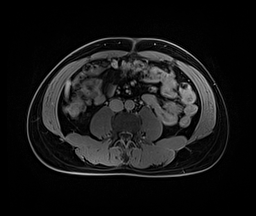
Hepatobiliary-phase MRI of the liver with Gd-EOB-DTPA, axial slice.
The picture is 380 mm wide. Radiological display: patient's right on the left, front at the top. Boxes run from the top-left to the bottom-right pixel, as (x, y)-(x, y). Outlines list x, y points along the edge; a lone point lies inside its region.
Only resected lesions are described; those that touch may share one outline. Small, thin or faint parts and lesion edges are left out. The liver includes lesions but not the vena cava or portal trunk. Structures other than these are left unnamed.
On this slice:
- Right paraspinal musculature: outline (105, 141) (110, 141) (107, 144) (109, 148) (115, 147) (119, 151) (120, 155) (116, 158) (120, 160) (118, 164) (89, 161) (87, 159) (81, 158) (76, 152) (79, 147)
- Left paraspinal musculature: outline (143, 144) (149, 144) (161, 148) (170, 149) (174, 152) (174, 157) (166, 162) (162, 161) (159, 163) (151, 163) (144, 167) (136, 167) (131, 163) (132, 150) (134, 148) (138, 148) (141, 151) (143, 149)